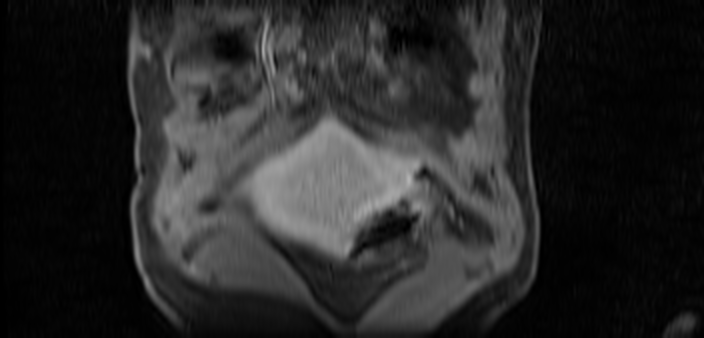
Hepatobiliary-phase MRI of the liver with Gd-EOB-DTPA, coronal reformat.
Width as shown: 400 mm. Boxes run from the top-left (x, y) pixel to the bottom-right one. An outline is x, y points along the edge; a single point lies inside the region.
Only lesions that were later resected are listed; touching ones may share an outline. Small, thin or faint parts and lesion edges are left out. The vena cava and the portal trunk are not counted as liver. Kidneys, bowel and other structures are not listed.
The liver occupies outline 317,121 340,121 353,137 360,137 367,148 376,148 379,153 410,153 421,159 413,175 413,188 363,223 346,258 331,258 318,242 273,231 258,220 256,202 242,188 242,180 261,158 277,158 278,154 283,158 316,130.
This slice passes through no resected lesion.